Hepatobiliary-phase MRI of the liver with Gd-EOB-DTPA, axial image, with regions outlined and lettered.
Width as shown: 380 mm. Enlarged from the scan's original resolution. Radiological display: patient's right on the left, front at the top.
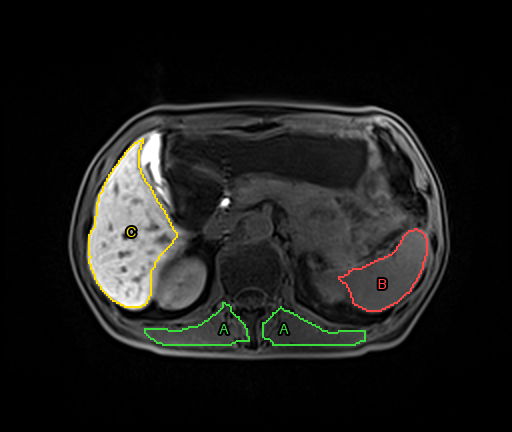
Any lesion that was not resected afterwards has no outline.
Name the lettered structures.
A: back muscle group (paraspinal)
B: spleen
C: liver